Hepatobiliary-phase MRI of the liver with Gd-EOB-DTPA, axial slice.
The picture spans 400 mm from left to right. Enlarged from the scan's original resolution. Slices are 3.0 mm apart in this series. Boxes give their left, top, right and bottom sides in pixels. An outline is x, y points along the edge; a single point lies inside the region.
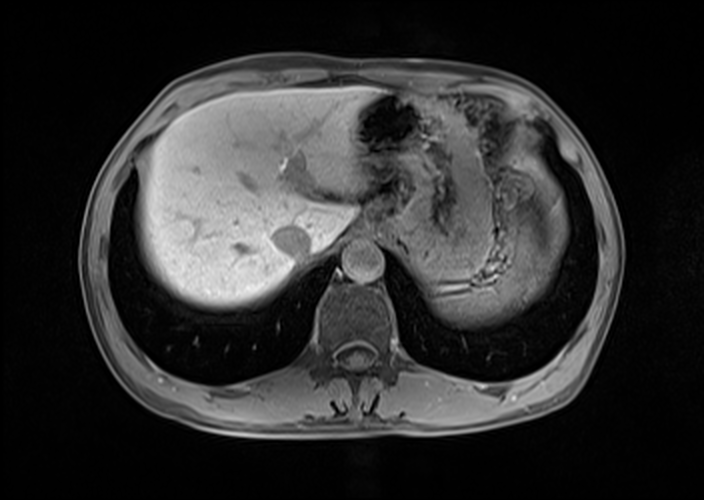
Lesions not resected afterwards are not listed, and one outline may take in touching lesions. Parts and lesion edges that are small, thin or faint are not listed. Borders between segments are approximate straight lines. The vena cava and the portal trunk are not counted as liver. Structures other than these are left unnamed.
The liver lies at outline (352, 84) (375, 90) (357, 110) (353, 122) (353, 185) (345, 191) (320, 189) (307, 198) (355, 202) (359, 209) (351, 225) (319, 253) (310, 253) (310, 238) (299, 225) (290, 223) (280, 229) (269, 241) (295, 263) (275, 289) (257, 299) (204, 305) (168, 287) (152, 265) (142, 233) (144, 166) (154, 140) (168, 124) (224, 94). The spleen is seen at outline (524, 238) (529, 240) (529, 265) (525, 266) (517, 295) (483, 313) (456, 311) (450, 307) (452, 300) (470, 290) (497, 286) (502, 274) (514, 269) (518, 255) (516, 244).
This slice passes through no resected lesion.